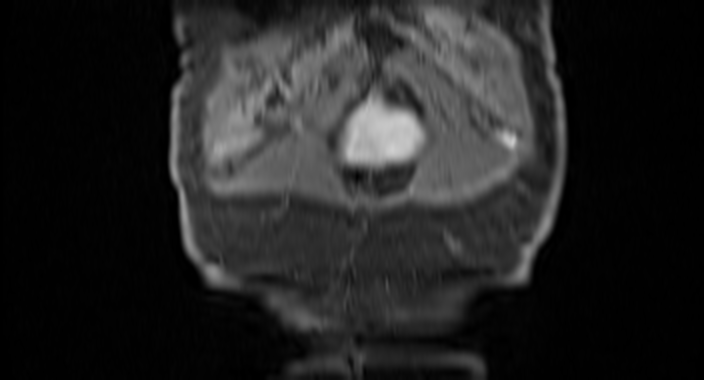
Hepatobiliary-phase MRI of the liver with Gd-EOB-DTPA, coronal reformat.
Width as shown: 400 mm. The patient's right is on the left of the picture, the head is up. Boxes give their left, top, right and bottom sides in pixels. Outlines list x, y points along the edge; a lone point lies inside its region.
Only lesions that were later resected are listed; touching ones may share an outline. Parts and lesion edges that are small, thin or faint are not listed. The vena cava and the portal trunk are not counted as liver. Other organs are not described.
Liver: outline (369, 100) (384, 100) (393, 111) (412, 111) (419, 117) (423, 141) (410, 163) (361, 168) (359, 163) (347, 163) (342, 156) (344, 122).
This slice passes through no resected lesion.